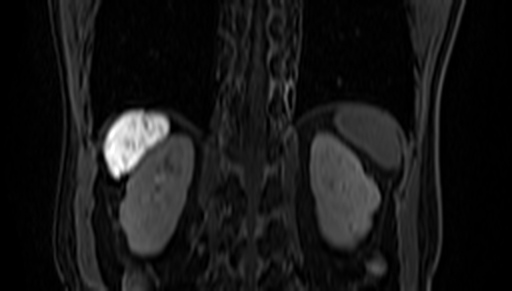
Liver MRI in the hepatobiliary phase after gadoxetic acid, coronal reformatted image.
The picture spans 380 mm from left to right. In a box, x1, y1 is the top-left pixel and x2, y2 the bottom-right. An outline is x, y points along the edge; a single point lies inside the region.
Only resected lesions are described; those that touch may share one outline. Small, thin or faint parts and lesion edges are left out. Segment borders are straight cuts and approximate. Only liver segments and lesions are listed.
{"segment VI": "outline 111,129 167,129 167,132 161,140 151,144 126,173 118,173 115,177 104,152 106,138", "segment VII": "outline 125,113 160,113 167,122 167,128 114,128"}
No resected lesion lies on this slice.